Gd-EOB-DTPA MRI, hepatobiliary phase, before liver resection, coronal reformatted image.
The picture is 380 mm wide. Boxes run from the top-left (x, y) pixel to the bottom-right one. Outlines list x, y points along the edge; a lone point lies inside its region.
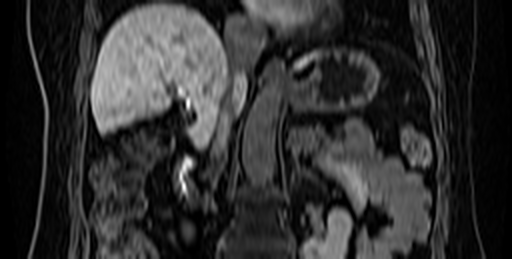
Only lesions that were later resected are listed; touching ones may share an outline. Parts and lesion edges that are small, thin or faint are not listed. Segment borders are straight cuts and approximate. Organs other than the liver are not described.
Couinaud segment I lies at outline 235,73 244,73 247,78 247,91 243,108 239,112 234,112 230,104 230,94 227,92 221,98 221,104 215,117 214,102 220,89 224,87 226,81 232,79. Couinaud segment V occupies outline 92,89 173,89 173,91 169,94 171,99 167,108 159,108 157,112 145,112 143,116 137,116 135,120 131,120 129,124 119,124 117,128 109,128 106,133 101,133 92,112 and outline 176,89 219,89 213,102 215,124 202,145 195,145 188,132 196,124 198,114 188,98. Couinaud segment VIII lies at outline 152,0 173,0 175,4 192,8 213,29 225,53 227,75 222,88 92,88 100,49 112,25 133,8 138,8 141,4 150,4.